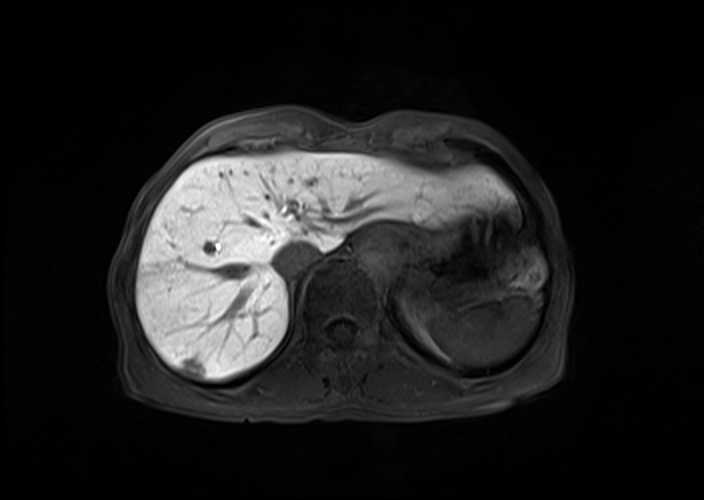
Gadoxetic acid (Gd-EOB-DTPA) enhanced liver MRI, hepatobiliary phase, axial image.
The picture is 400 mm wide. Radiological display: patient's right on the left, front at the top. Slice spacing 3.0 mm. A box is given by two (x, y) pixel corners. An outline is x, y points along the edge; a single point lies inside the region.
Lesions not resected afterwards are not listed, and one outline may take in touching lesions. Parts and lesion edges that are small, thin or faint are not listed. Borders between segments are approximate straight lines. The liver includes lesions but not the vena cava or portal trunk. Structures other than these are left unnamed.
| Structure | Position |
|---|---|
| liver | outline (282, 152) (357, 152) (426, 172) (479, 164) (509, 186) (515, 203) (478, 209) (439, 227) (372, 219) (342, 233) (343, 241) (325, 253) (309, 241) (290, 239) (275, 256) (287, 290) (285, 337) (255, 367) (233, 377) (184, 375) (152, 347) (136, 301) (136, 260) (152, 212) (198, 160) |
| spleen | outline (512, 298) (519, 298) (531, 306) (533, 317) (529, 329) (505, 355) (490, 357) (489, 361) (464, 361) (450, 353) (446, 340) (432, 325) (440, 320) (463, 320) (464, 316) (480, 308) (503, 308) |
| hepatic lesion | outline (186, 356) (191, 356) (194, 360) (197, 358) (203, 364) (205, 373) (201, 377) (198, 377) (197, 375) (186, 375) (184, 373) (184, 364) (182, 363) (182, 360); in segment VII; measuring 15 mm on this slice; hypointense relative to the liver |